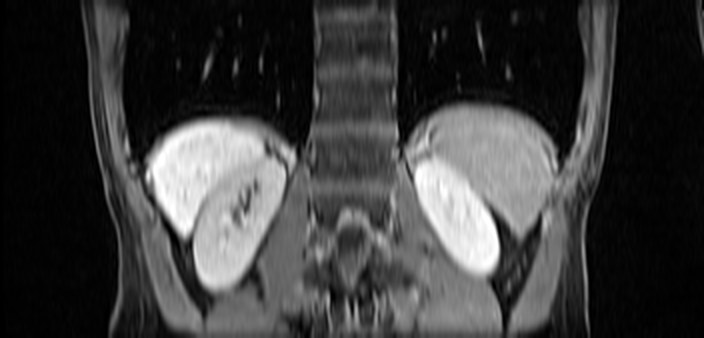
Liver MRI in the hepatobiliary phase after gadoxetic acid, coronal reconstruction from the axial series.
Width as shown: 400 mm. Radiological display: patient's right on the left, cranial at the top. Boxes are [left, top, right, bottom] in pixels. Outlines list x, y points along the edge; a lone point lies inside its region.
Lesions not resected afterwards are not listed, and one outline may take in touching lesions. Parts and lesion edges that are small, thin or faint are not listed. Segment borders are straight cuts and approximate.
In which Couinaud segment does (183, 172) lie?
Segment VI (right posterior section, inferior).
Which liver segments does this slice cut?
Segments VI and VII.